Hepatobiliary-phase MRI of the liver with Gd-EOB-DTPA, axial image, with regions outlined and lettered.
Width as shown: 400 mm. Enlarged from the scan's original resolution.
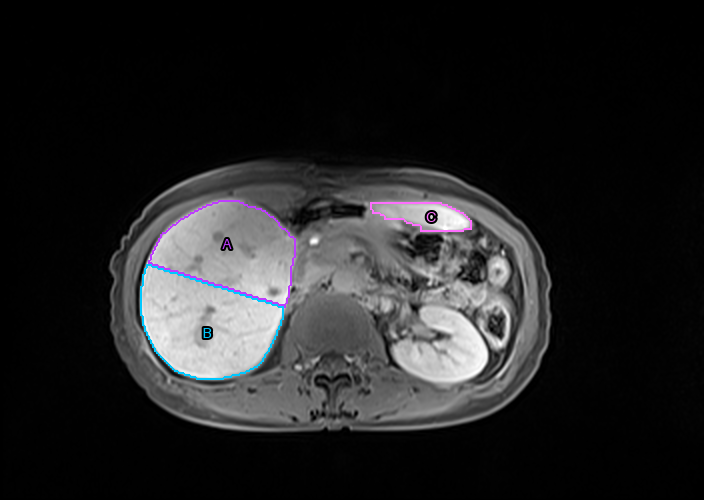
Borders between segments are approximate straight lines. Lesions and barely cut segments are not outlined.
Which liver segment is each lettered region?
A: segment 5
B: segment 6
C: segment 3